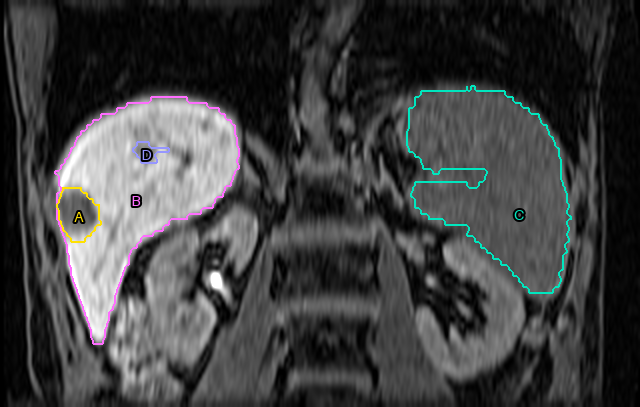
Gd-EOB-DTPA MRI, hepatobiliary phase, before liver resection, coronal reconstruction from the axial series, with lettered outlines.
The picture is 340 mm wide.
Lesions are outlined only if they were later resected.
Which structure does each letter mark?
A: liver lesion (later resected)
B: liver
C: spleen
D: liver lesion (later resected)